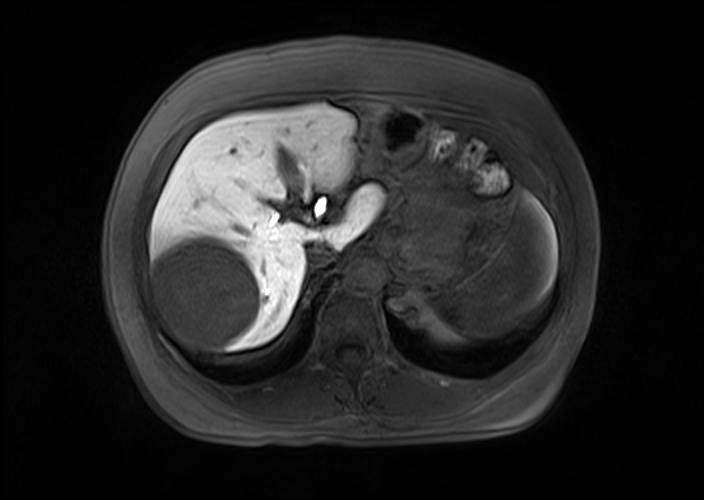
Preoperative liver MRI, hepatobiliary phase (gadoxetate), transverse slice.
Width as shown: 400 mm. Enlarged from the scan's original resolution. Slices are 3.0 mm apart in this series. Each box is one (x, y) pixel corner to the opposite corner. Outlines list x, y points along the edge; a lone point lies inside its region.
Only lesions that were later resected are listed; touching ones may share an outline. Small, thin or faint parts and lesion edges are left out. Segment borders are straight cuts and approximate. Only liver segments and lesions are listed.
Anatomy and findings:
- Segment I: outline 364,184 379,184 385,192 385,203 381,213 355,239 343,249 334,249 325,239 308,237 308,228 325,228 337,224 344,217 350,198
- Segment III: outline 526,192 533,194 535,199 549,212 555,228 555,243 557,244 555,275 547,289 539,297 538,292 544,287 548,275 548,248 546,247 544,228 540,223 540,218 528,203
- Segment IV: outline 302,108 341,110 357,122 355,157 349,177 341,187 326,191 310,179 306,168 285,143 272,143 270,147 254,115
- Segment V: outline 248,114 255,116 273,152 275,171 285,190 281,201 267,202 273,208 271,219 278,224 293,222 307,228 307,239 301,242 301,257 156,205 172,166 200,132 220,120
- Segment VI: outline 154,206 303,260 303,275 293,309 273,337 253,347 192,351 170,333 148,293 152,257 150,216
- Lesion: outline 198,234 219,238 241,252 247,258 259,288 259,315 253,327 235,343 219,351 202,351 182,343 162,323 150,297 150,270 158,252 178,240; in segment VI; longest diameter 69 mm here; darker than the surrounding parenchyma